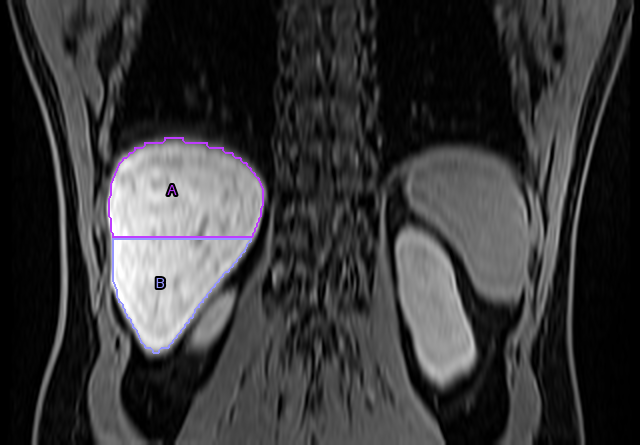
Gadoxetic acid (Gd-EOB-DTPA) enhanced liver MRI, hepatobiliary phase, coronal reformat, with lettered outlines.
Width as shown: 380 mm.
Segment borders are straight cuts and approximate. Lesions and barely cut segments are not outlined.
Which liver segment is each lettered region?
A: segment VII
B: segment VI